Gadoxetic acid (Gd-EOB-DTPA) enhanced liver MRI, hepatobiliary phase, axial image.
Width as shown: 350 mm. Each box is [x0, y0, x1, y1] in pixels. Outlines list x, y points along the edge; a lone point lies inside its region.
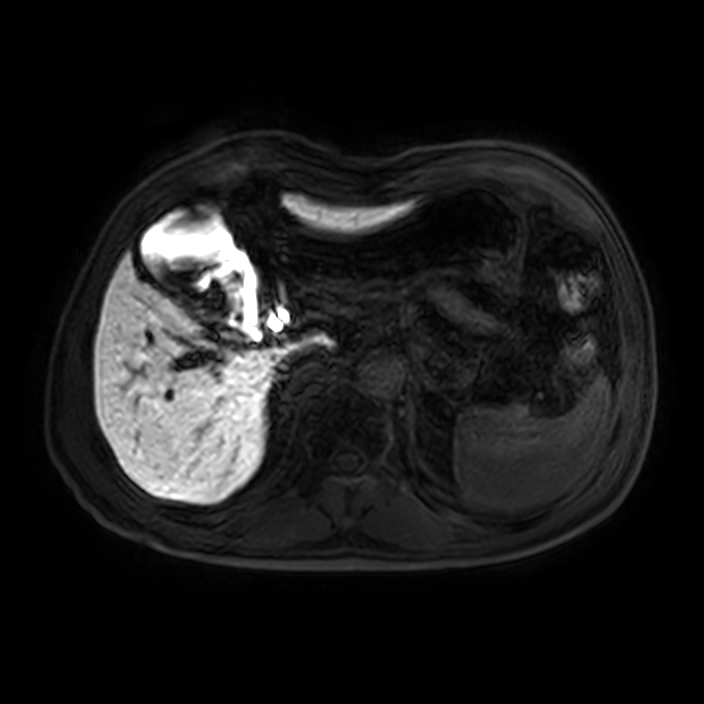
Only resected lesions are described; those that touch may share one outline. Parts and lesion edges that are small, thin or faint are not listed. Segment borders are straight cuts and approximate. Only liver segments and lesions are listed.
{"segment III": "outline 288,194 297,194 314,204 330,208 377,208 396,204 405,204 407,207 401,213 371,227 344,231 322,227 296,215 284,203 284,198", "segment V": "outline 124,260 140,288 147,288 164,304 183,312 202,332 252,348 279,346 287,355 281,361 253,369 98,399 94,371 96,336 108,292", "segment VI": "outline 260,366 273,370 269,387 261,398 263,449 257,467 241,485 217,501 194,503 154,495 124,471 98,421 96,398 107,400 179,386"}
No lesion that was later resected is cut by this slice.